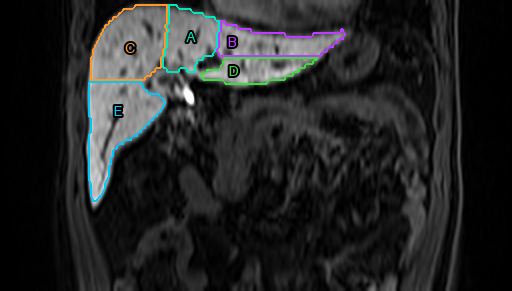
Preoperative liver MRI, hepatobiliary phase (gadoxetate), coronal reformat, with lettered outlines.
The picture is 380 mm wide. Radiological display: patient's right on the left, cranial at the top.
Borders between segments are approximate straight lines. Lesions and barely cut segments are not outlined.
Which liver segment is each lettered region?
A: segment IV
B: segment II
C: segment VIII
D: segment III
E: segment V